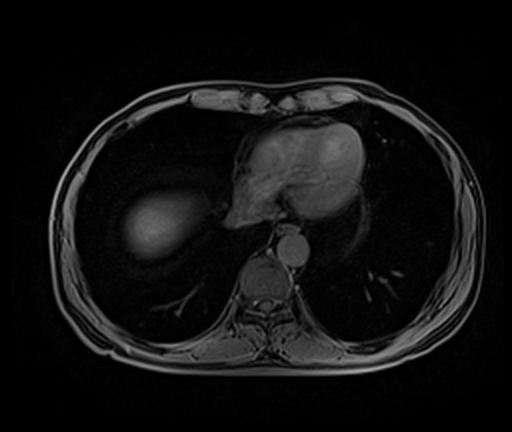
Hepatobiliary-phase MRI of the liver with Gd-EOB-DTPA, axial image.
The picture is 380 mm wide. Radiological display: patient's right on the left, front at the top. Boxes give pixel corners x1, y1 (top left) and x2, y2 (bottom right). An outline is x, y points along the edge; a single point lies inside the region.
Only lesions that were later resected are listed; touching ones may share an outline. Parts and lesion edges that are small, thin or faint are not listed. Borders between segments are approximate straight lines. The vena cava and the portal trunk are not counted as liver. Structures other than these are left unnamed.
Liver: x1=132 y1=204 x2=181 y2=251.
No lesion that was later resected is cut by this slice.